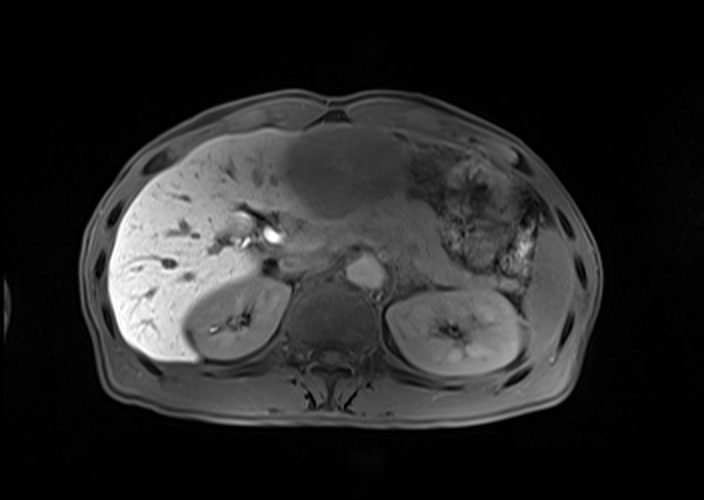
Hepatobiliary-phase MRI of the liver with Gd-EOB-DTPA, axial image.
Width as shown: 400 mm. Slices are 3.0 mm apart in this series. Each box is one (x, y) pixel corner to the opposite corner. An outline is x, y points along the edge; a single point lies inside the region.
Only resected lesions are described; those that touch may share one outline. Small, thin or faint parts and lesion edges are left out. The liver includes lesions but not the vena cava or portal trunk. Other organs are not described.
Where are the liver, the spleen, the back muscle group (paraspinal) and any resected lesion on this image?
The liver lies at outline 324,122 357,122 411,142 401,211 383,225 342,227 275,205 269,213 249,203 236,205 219,245 235,246 261,265 218,287 183,318 183,337 197,352 197,361 152,359 132,347 108,299 108,262 120,220 150,178 216,136 313,128. The spleen occupies (526, 232) to (569, 341). The right back muscle group (paraspinal) lies at (168, 366) to (323, 411). The left back muscle group (paraspinal) lies at outline 368,368 381,368 392,382 428,390 493,391 479,405 461,411 368,417 348,407 349,397 336,401 340,382 353,382 356,390 370,385 360,379. Liver lesion: (282, 124) to (411, 221), longest diameter 76 mm here, hypointense relative to the liver.